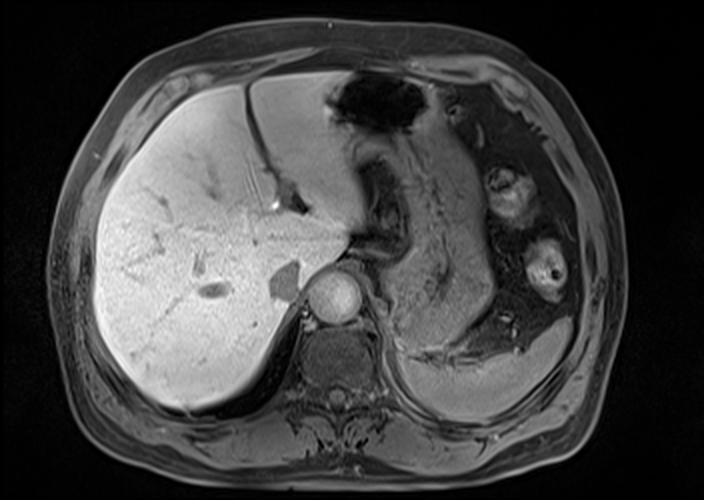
Hepatobiliary-phase MRI of the liver with Gd-EOB-DTPA, transverse slice.
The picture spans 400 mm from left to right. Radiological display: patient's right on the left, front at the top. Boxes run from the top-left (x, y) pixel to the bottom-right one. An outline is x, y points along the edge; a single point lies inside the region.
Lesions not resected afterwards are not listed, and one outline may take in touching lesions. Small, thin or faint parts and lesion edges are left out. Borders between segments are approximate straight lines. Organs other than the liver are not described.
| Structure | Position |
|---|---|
| segment I | (312, 243) |
| segment III | (293, 119) |
| segment IV | (210, 131) |
| segment VII | (189, 350) |
| segment VIII | (164, 231) |